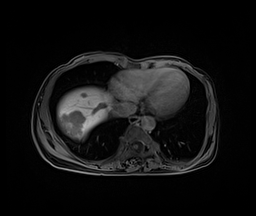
Liver MRI in the hepatobiliary phase after gadoxetic acid, transverse slice.
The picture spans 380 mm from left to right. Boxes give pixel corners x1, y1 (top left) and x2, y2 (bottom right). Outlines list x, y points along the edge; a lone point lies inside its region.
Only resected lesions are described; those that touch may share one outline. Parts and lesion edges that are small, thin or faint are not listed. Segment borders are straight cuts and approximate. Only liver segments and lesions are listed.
Segment VII (right posterior section, superior): outline 77,90 81,92 106,112 106,114 102,119 94,124 83,136 80,138 73,138 70,137 59,127 57,120 59,118 58,108 60,102 66,95. Segment VIII (right anterior section, superior): outline 81,89 97,89 107,94 110,98 110,103 111,104 110,109 107,111 105,111 81,91 80,91 79,90. Hepatic lesion 1 lies at x1=57 y1=111 x2=85 y2=138, located in segment VII, measuring 44 mm on this slice, hypointense relative to the liver. Hepatic lesion 2 occupies x1=81 y1=93 x2=86 y2=97, 9 mm across on this slice, darker than the surrounding parenchyma.